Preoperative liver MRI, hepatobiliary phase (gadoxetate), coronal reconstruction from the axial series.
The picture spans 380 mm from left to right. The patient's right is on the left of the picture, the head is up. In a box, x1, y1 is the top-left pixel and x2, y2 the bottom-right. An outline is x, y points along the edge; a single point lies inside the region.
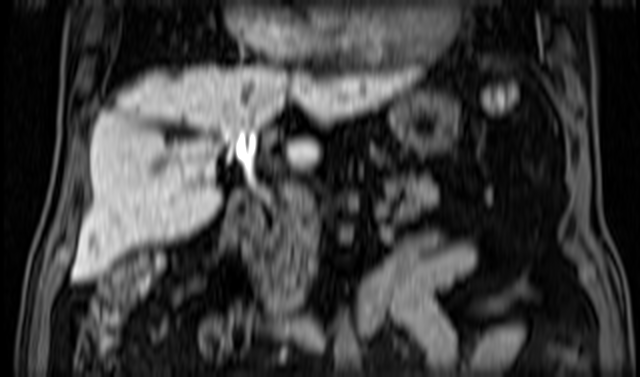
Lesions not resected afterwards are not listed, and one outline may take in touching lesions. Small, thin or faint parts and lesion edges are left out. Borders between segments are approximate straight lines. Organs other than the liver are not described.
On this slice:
- Segment I: outline 289,135 314,135 319,142 319,157 310,170 293,170 288,163 286,142
- Segment II: outline 345,71 422,71 423,75 412,87 391,93 366,117 355,117 352,123 311,123 292,99 292,83 322,82 325,77 342,77
- Segment IV: outline 210,65 282,71 291,83 291,99 278,117 257,134 229,140 213,160 221,193 191,188 166,163 178,157 185,135 202,131 156,116 208,88 204,78 216,75
- Segment V: outline 93,153 177,153 165,163 191,189 221,194 217,210 186,241 144,241 107,264 96,282 77,288 72,266 80,251 80,225 90,216 88,207 96,204
- Segment VIII: outline 193,65 215,71 203,78 209,86 197,87 186,105 165,105 154,117 141,119 143,130 158,130 176,141 177,152 88,151 96,119 116,104 123,88 149,71 190,71
No resected lesion lies on this slice.